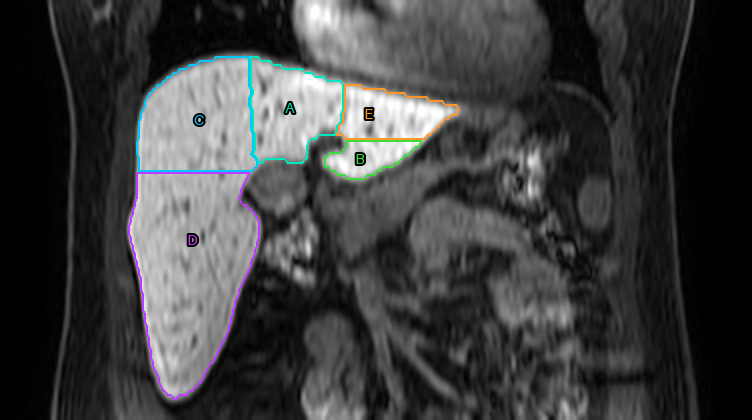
Preoperative liver MRI, hepatobiliary phase (gadoxetate), coronal reformat, with regions outlined and lettered.
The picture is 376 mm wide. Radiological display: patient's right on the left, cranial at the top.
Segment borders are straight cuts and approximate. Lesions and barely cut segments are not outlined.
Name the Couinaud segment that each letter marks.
A: segment IV
B: segment III
C: segment VIII
D: segment V
E: segment II